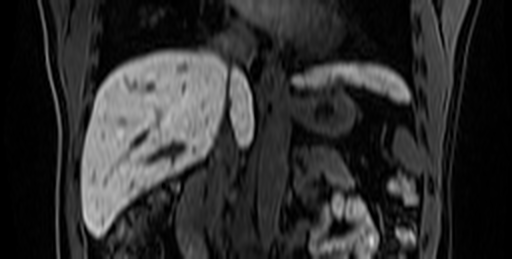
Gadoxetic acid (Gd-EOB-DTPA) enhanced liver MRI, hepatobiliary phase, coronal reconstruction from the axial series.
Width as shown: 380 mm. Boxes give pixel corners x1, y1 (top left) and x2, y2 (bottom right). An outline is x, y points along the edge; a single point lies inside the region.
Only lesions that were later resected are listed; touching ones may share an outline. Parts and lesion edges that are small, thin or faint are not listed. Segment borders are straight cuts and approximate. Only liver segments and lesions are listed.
Segment 1 occupies x1=226 y1=69 x2=253 y2=149. Segment 2: x1=292 y1=61 x2=411 y2=100. Segment 5 lies at outline 86,146 163,146 157,150 159,154 182,154 188,146 213,148 182,173 141,189 123,209 115,211 103,237 95,238 84,221 80,193 84,189. Segment 8 occupies x1=86 y1=53 x2=227 y2=145.